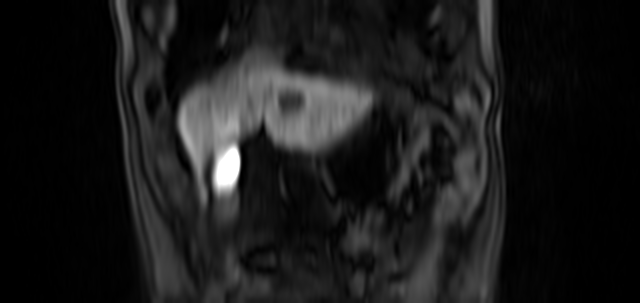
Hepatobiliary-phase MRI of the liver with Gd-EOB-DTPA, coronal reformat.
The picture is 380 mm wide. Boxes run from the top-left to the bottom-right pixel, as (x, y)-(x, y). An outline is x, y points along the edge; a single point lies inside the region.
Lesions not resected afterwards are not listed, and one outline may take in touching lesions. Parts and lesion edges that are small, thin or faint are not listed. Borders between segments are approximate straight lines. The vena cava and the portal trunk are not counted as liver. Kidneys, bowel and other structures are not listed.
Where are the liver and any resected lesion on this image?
The liver occupies outline (256, 61) (275, 61) (291, 76) (324, 76) (327, 81) (364, 86) (371, 92) (371, 104) (343, 135) (327, 145) (313, 145) (311, 150) (306, 145) (282, 145) (261, 120) (256, 130) (217, 140) (195, 166) (180, 129) (182, 102) (195, 86) (212, 81) (221, 71) (250, 71). The liver lesion lies at outline (279, 91) (302, 91) (303, 92) (305, 97) (305, 104) (303, 109) (299, 110) (297, 112) (297, 119) (296, 120) (279, 120) (278, 119) (278, 92), in segment III, measuring 22 mm on this slice, hypointense to the surrounding liver.